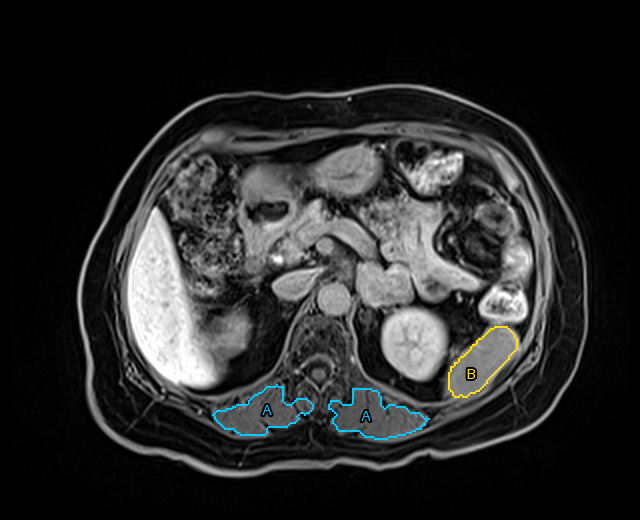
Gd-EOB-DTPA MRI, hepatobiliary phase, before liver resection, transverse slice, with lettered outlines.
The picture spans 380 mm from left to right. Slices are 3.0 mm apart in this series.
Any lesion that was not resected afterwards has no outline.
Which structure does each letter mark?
A: back muscle group (paraspinal)
B: spleen